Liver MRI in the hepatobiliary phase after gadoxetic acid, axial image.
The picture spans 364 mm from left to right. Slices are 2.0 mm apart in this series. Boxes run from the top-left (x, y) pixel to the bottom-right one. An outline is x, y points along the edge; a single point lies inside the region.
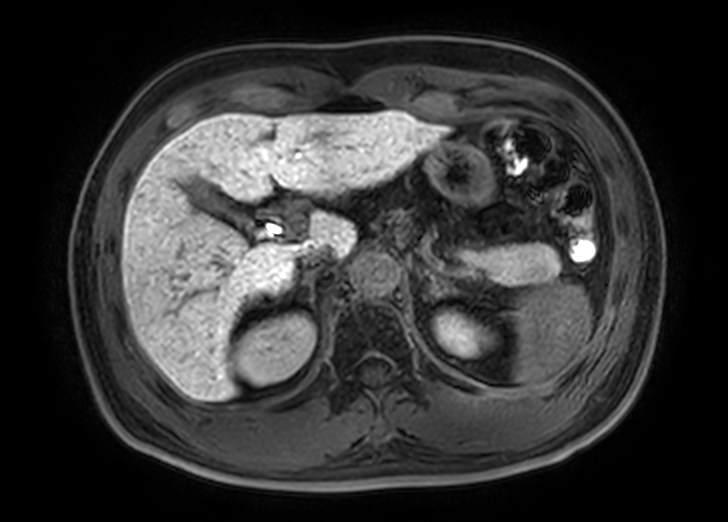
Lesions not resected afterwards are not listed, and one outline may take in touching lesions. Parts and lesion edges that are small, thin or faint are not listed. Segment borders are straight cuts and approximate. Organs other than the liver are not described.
{"S1": "(327, 230)", "S3": "(318, 152)", "S4": "(232, 150)", "S5": "(162, 234)", "S6": "(183, 320)", "hepatic lesion 1": "(314, 126) to (335, 155); located in S3; longest diameter 16 mm here", "hepatic lesion 2": "(328, 176) to (337, 185); located in S3; measuring 5 mm on this slice; darker than the surrounding parenchyma"}